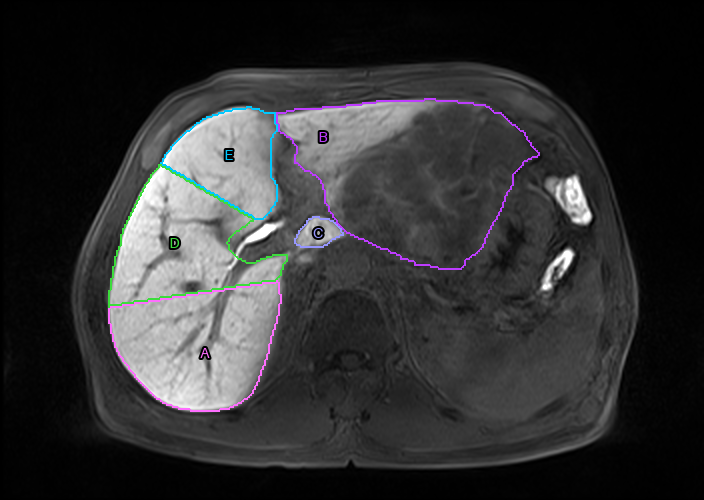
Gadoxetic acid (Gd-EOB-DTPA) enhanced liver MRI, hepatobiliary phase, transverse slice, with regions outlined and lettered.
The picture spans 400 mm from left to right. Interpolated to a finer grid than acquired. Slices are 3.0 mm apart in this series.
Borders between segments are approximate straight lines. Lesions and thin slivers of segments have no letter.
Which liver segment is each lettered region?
A: segment VII
B: segment III
C: segment I
D: segment VIII
E: segment IV